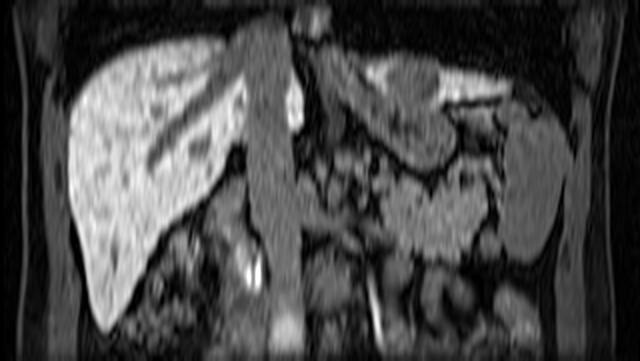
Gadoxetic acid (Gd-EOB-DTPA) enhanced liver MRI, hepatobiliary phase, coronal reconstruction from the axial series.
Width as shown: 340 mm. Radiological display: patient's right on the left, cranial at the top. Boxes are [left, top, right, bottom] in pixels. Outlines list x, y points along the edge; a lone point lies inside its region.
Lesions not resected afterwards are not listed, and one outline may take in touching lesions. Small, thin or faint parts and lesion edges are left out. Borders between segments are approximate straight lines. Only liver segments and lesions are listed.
S1 occupies outline 289,73 295,74 303,91 303,122 298,129 288,128 282,105. S2 lies at outline 389,56 422,56 439,68 466,68 469,73 486,73 489,79 506,79 505,94 487,95 484,101 442,101 432,112 381,112 378,102 386,97 366,69 371,62 386,62. S5: outline 82,130 237,130 237,133 229,142 223,167 205,191 199,180 187,180 178,168 167,168 174,159 164,151 139,146 126,134 83,134. S6 occupies outline 72,130 126,135 139,147 164,152 173,159 167,169 178,169 203,187 196,202 157,232 127,303 110,326 98,325 90,303 70,201. S7: outline 205,39 222,39 225,45 231,46 235,55 209,55 204,43. S8 occupies outline 183,34 208,34 203,43 209,56 239,57 239,71 249,97 247,117 240,129 72,129 76,102 95,73 106,68 115,56 138,51 141,45 158,45 161,39 181,39. The focal liver lesion lies at outline 389,56 422,56 425,62 437,63 441,77 437,100 431,102 432,112 380,111 378,102 386,100 386,80 382,74 390,66, located in S2, 39 mm across on this slice, hypointense relative to the liver.